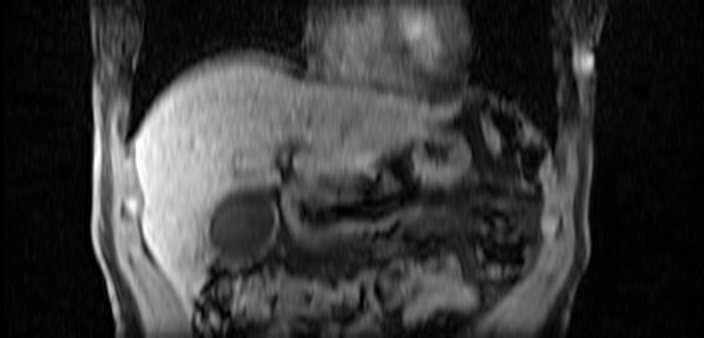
Hepatobiliary-phase MRI of the liver with Gd-EOB-DTPA, coronal reformat.
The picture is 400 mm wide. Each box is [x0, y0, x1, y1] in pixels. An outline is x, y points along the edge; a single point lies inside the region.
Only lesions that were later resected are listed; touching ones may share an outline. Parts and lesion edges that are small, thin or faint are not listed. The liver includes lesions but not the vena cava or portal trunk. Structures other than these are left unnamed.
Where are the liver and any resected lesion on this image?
The liver is seen at outline 211,53 278,53 291,61 269,67 282,69 289,79 357,85 455,109 424,136 411,136 352,173 299,173 294,159 308,143 282,142 275,154 276,184 233,189 213,207 203,233 209,254 205,278 191,310 185,311 144,236 136,138 160,96.
This slice passes through no resected lesion.